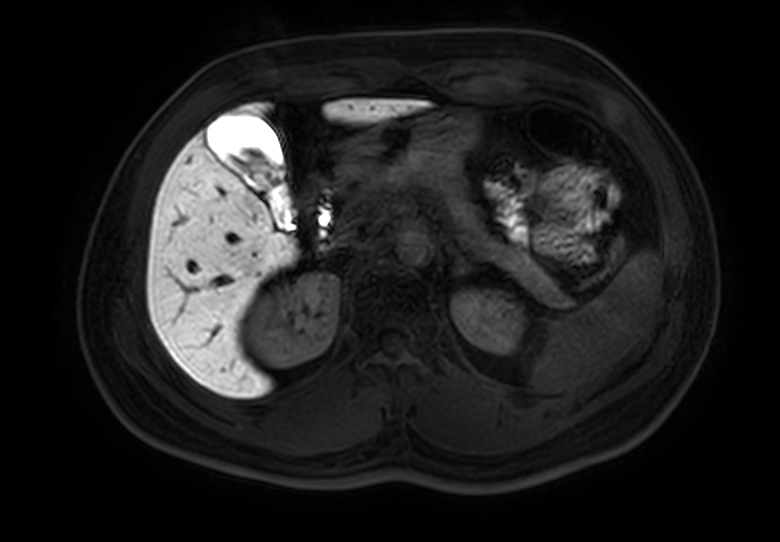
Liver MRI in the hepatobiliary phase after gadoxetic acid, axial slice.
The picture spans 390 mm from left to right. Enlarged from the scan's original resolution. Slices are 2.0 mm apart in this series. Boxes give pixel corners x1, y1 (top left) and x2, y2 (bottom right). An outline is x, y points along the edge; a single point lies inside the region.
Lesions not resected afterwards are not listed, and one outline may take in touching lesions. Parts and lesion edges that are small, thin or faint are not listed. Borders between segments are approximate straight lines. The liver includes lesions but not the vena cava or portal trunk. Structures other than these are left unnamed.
The liver lies at x1=144 y1=134 x2=297 y2=401 and x1=322 y1=98 x2=435 y2=127. Spleen: outline 640,254 649,254 655,260 661,276 661,295 639,339 587,381 556,389 555,393 540,393 532,383 532,366 544,351 550,330 564,318 579,316 594,300 603,298 618,274. Right paraspinal muscle group: x1=258 y1=376 x2=393 y2=451. Left paraspinal muscle group: x1=402 y1=366 x2=543 y2=455.